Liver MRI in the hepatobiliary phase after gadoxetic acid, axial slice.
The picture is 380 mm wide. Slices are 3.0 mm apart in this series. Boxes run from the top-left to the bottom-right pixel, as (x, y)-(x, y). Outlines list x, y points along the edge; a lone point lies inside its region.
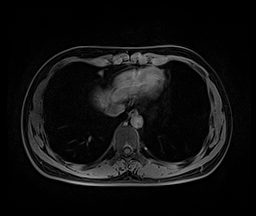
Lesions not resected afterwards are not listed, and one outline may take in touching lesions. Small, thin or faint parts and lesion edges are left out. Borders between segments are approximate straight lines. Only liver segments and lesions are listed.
Located structures:
- Segment VIII: (101, 99)
This slice passes through no resected lesion.